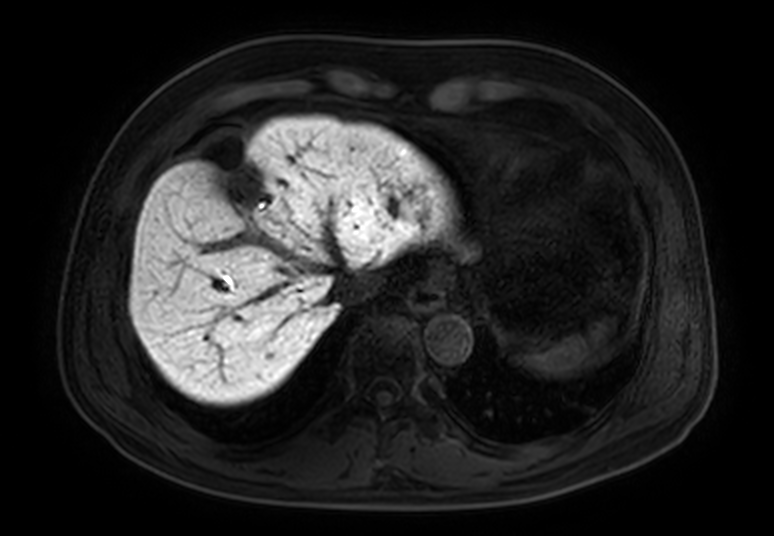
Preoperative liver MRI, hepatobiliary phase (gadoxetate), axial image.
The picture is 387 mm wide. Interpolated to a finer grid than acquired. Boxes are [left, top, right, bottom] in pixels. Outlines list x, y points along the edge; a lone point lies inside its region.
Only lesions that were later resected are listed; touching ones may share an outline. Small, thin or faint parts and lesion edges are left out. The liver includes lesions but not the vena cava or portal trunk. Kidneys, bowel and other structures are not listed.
The liver occupies outline 314,114 375,128 415,148 447,182 457,229 449,239 424,241 425,251 387,265 334,271 327,294 335,302 333,319 297,358 285,381 271,391 231,403 196,399 156,371 132,315 136,226 146,198 178,164 197,160 225,172 246,159 246,138 262,122. The spleen is seen at outline 604,322 609,322 613,326 613,337 591,361 561,373 536,371 528,363 528,358 532,354 541,356 553,352 554,348 559,348 564,342 577,340 578,336 587,336 594,330 599,330. The hepatic lesion is seen at outline 400,178 423,180 433,190 435,211 427,223 421,225 402,223 399,219 392,219 390,214 380,207 378,201 380,190, 30 mm across on this slice.